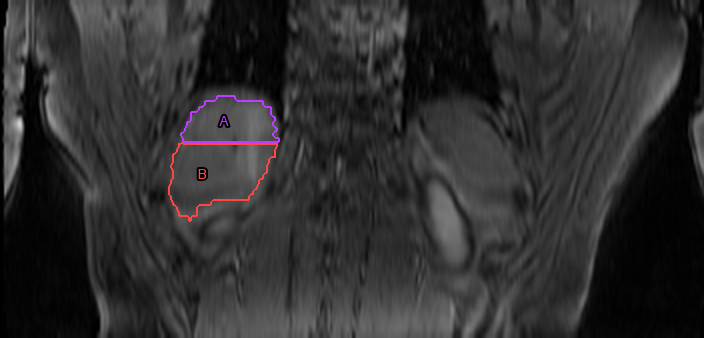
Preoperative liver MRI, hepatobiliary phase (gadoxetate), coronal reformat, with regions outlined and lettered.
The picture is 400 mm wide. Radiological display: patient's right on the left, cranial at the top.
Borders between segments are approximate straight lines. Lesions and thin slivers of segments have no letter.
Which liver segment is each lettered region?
A: Couinaud segment VII
B: Couinaud segment VI